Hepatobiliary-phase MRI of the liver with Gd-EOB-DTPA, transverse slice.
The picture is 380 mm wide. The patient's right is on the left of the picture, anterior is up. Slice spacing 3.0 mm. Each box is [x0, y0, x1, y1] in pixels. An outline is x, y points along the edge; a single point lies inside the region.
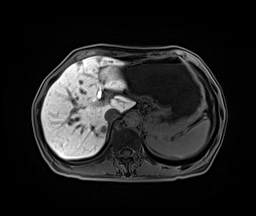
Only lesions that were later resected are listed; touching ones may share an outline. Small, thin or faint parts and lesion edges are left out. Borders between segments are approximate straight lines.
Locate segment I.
[107, 95, 135, 112].
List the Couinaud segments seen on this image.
Segments I, III, IV, VII and VIII.
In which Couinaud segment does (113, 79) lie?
Segment III.
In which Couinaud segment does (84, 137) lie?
Segment VII.